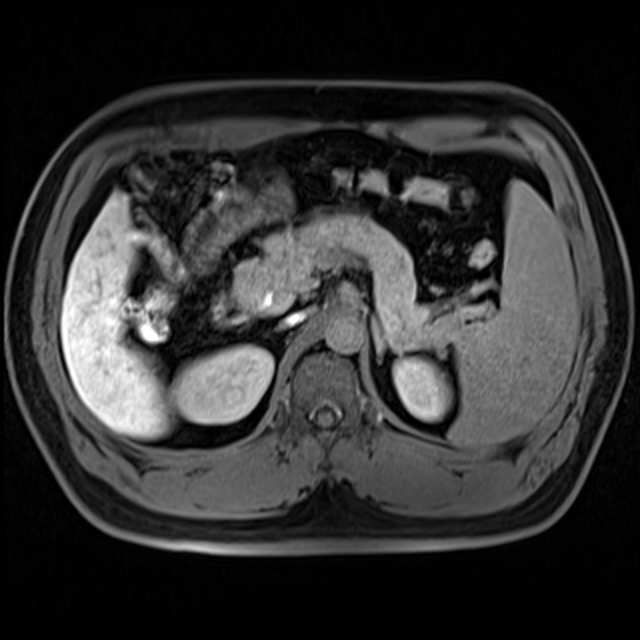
Gadoxetic acid (Gd-EOB-DTPA) enhanced liver MRI, hepatobiliary phase, transverse slice.
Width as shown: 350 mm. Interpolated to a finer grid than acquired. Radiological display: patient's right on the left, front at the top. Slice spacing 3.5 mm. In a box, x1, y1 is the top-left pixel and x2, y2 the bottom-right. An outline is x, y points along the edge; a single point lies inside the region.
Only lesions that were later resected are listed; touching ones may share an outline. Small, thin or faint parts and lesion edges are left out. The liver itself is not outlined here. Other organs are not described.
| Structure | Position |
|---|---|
| spleen | x1=450 y1=182 x2=575 y2=445 |
| right paraspinal muscle group | x1=138 y1=438 x2=319 y2=519 |
| left paraspinal muscle group | x1=336 y1=436 x2=523 y2=517 |